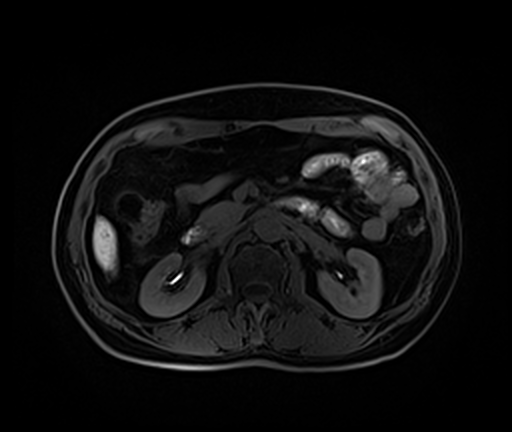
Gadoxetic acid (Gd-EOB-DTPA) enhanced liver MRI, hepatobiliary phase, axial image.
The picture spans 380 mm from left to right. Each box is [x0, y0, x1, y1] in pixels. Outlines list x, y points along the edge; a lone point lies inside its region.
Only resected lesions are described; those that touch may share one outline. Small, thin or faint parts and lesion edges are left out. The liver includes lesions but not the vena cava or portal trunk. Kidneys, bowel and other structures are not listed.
The liver occupies outline 100,218 111,226 115,238 115,257 111,269 106,269 98,261 94,249 94,228. The right paraspinal muscle group occupies outline 214,312 227,312 232,318 241,316 247,320 249,333 241,336 239,347 222,347 219,351 180,349 177,345 166,343 154,333 166,326 191,328 200,318. Left paraspinal muscle group: outline 294,312 315,314 320,322 330,328 340,324 363,328 365,337 357,343 333,351 280,347 272,335 272,324 276,318 281,318 285,324 288,316.